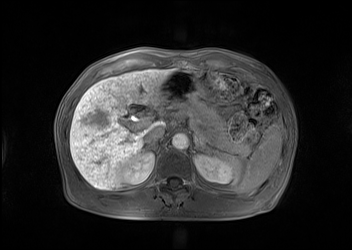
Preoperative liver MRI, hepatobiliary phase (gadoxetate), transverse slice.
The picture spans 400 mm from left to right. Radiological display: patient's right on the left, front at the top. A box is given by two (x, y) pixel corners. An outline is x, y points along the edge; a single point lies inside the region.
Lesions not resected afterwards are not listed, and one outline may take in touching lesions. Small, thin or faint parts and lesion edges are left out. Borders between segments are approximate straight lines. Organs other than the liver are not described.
{"Couinaud segment I": "outline (154, 121) (163, 121) (165, 123) (165, 124) (164, 125) (154, 125) (153, 127) (150, 130) (149, 130) (146, 133) (143, 133) (142, 131) (144, 129) (146, 129)", "Couinaud segment III": "outline (149, 69) (170, 70) (159, 87) (161, 98) (157, 104) (144, 102) (144, 89) (142, 86) (140, 71)", "Couinaud segment IV": "outline (131, 72) (139, 72) (141, 82) (139, 90) (142, 93) (143, 102) (131, 102) (124, 106) (93, 86) (102, 80)", "Couinaud segment V": "outline (91, 87) (94, 87) (127, 110) (126, 114) (123, 116) (120, 115) (117, 118) (117, 122) (122, 127) (128, 129) (134, 135) (139, 133) (144, 134) (71, 154) (70, 130) (74, 112) (83, 95)", "Couinaud segment VI": "outline (140, 136) (142, 136) (140, 148) (119, 166) (117, 171) (117, 183) (111, 188) (111, 190) (100, 189) (92, 185) (81, 174) (73, 160) (72, 155)", "lesion": "(79, 109)-(108, 128); in Couinaud segment V; measuring 36 mm on this slice; hypointense to the surrounding liver"}